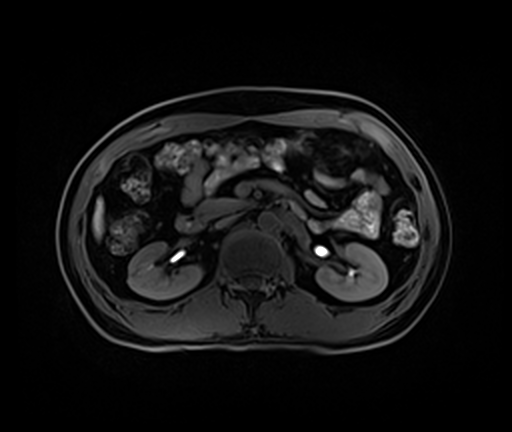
Gadoxetic acid (Gd-EOB-DTPA) enhanced liver MRI, hepatobiliary phase, axial image.
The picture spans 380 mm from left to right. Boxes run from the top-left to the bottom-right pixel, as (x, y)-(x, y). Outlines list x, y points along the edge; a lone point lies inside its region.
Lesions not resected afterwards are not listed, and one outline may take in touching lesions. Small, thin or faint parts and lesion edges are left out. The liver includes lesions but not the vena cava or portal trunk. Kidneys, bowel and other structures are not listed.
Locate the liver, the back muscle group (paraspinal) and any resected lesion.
The liver lies at (94, 194)-(103, 241). The right back muscle group (paraspinal) occupies (134, 290)-(245, 333). The left back muscle group (paraspinal) is seen at (256, 290)-(379, 335).
No lesion that was later resected is cut by this slice.